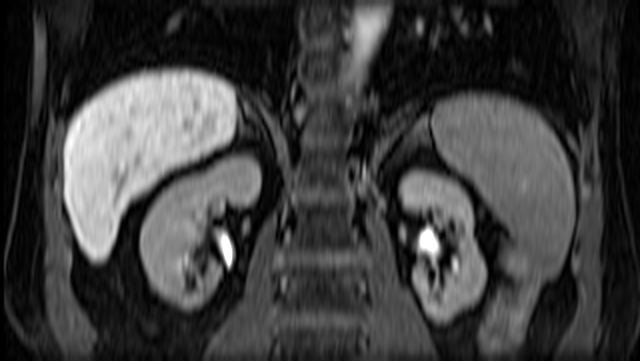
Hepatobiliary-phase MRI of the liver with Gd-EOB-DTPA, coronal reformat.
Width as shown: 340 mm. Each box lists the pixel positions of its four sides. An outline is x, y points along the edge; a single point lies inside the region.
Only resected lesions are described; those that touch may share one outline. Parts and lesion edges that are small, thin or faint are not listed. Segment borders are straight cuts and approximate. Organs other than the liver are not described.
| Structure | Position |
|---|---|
| segment 6 | outline (67, 141) (225, 141) (225, 145) (211, 146) (190, 163) (167, 168) (146, 191) (131, 196) (119, 215) (109, 252) (105, 258) (90, 258) (78, 241) (64, 195) |
| segment 7 | outline (157, 68) (196, 68) (199, 73) (212, 73) (215, 79) (224, 79) (235, 97) (231, 139) (68, 140) (76, 114) (99, 90) (116, 85) (119, 79) (132, 79) (135, 73) (154, 73) |
No resected lesion lies on this slice.